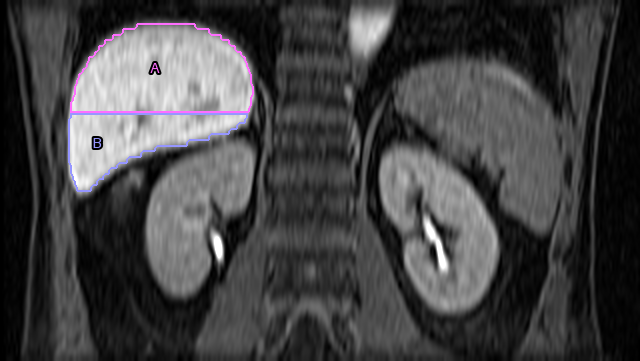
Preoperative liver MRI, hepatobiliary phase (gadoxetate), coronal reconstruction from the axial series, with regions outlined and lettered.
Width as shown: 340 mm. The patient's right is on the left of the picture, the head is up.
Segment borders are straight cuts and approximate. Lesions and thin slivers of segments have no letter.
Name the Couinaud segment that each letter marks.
A: segment VII (right posterior section, superior)
B: segment VI (right posterior section, inferior)